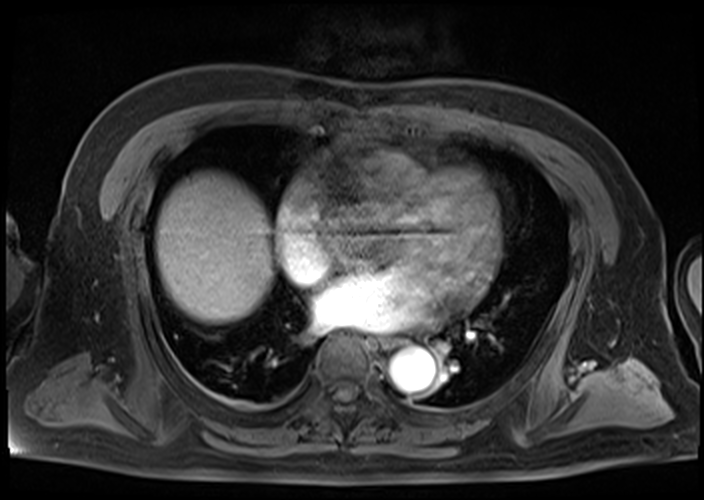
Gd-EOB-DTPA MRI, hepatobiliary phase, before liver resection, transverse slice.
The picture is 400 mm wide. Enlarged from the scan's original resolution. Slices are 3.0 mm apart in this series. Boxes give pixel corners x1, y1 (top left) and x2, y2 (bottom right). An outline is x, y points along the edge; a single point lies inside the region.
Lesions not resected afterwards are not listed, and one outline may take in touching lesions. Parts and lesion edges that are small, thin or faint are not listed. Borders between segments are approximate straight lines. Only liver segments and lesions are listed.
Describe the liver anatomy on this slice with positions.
Couinaud segment IV: outline 202,176 219,176 239,184 261,208 265,227 186,185 186,182. Couinaud segment VII occupies outline 238,306 251,307 245,313 229,319 204,319 188,313 201,312 202,310 219,310 220,308 237,308. Couinaud segment VIII is seen at outline 182,184 265,228 263,233 269,244 267,283 253,305 186,311 170,295 162,273 158,228 170,196.